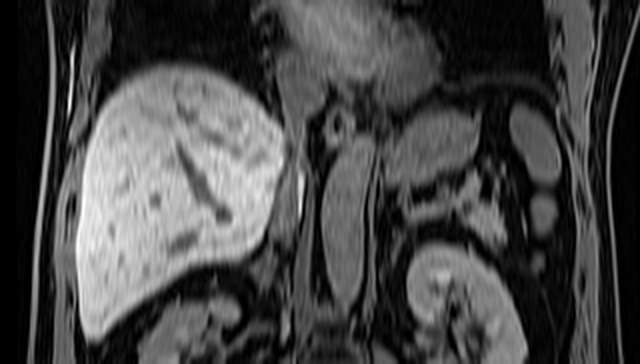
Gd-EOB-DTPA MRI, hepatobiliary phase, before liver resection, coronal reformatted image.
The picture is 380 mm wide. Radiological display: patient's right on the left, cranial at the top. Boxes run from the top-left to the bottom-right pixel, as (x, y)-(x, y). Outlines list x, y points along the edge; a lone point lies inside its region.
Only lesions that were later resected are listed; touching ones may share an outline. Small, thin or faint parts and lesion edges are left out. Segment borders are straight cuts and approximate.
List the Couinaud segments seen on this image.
Segments V and VIII.
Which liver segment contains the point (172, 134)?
Segment VIII.
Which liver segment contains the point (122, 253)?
Segment V.